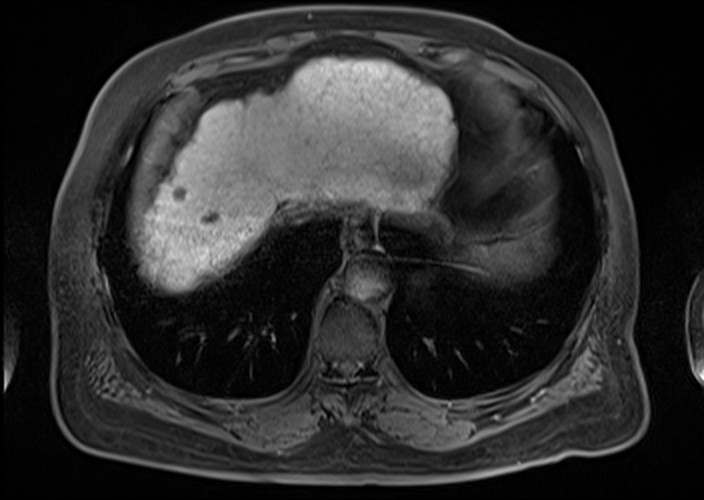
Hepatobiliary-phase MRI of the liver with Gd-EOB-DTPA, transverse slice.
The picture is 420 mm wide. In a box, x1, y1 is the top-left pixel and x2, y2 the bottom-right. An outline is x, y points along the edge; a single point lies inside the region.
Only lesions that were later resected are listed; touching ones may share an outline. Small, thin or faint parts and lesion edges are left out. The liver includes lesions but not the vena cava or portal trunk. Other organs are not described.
The liver lies at outline 322,58 387,60 421,76 447,96 455,135 449,169 439,191 417,211 355,189 343,195 286,197 237,255 200,269 191,289 168,291 164,278 146,257 142,232 156,194 164,182 178,177 176,160 198,133 200,118 222,102 249,104 256,98 281,98 304,64. The spleen occupies x1=480 y1=244 x2=523 y2=271. The liver lesion occupies x1=164 y1=268 x2=199 y2=291, longest diameter 21 mm here.